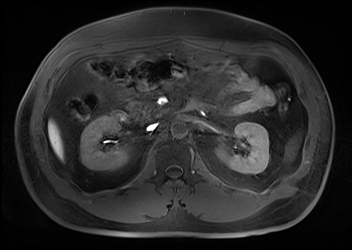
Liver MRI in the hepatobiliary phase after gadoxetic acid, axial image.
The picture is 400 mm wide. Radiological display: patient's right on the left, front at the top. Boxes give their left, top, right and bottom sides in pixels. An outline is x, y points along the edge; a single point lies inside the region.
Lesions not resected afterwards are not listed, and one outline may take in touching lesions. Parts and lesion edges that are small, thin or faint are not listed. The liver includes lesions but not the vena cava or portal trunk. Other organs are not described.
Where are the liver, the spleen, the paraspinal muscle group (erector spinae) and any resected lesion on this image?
The liver lies at outline (49, 118) (52, 119) (53, 122) (55, 124) (58, 130) (59, 137) (62, 144) (63, 159) (64, 160) (63, 162) (62, 162) (57, 157) (54, 151) (52, 149) (52, 147) (49, 141) (49, 138) (48, 137) (48, 119). The spleen occupies outline (296, 132) (298, 133) (298, 145) (297, 146) (297, 150) (294, 154) (294, 156) (291, 159) (287, 160) (286, 159) (286, 150) (288, 147) (288, 145) (289, 144) (290, 141) (292, 139) (293, 136) (295, 134). The right paraspinal muscle group (erector spinae) occupies outline (142, 183) (154, 185) (158, 192) (164, 187) (172, 190) (172, 198) (166, 206) (165, 214) (158, 217) (145, 216) (152, 221) (108, 219) (93, 205) (93, 199) (106, 194) (118, 197) (127, 191) (138, 189). Left paraspinal muscle group (erector spinae): outline (200, 182) (208, 182) (219, 187) (227, 193) (254, 193) (258, 196) (259, 202) (250, 215) (238, 220) (212, 221) (200, 218) (199, 215) (188, 211) (185, 204) (179, 197) (180, 189) (187, 188) (193, 190) (196, 184).
No resected lesion lies on this slice.